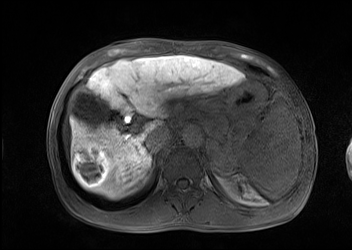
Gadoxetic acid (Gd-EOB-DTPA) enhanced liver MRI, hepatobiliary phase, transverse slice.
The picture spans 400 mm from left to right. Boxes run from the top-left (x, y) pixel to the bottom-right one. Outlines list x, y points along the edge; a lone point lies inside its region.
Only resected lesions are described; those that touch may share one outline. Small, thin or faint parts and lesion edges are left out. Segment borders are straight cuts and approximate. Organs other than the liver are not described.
Segment I is seen at outline 155,120 159,120 161,122 161,123 159,125 156,126 152,130 147,131 145,129 144,126 147,123 148,123 151,121 154,121. Segment III occupies outline 172,55 187,55 218,61 244,73 245,79 214,92 210,91 189,97 168,99 167,116 161,119 139,113 133,107 128,97 115,86 109,65 119,60. Segment IV is seen at outline 101,67 106,67 109,70 117,91 134,109 134,112 131,115 126,116 118,110 112,109 104,100 99,98 87,87 87,80. Segment VII is seen at outline 147,149 153,160 153,174 140,191 127,198 110,199 97,192 88,190 79,183 72,171 71,164. Segment VIII occupies outline 71,114 74,114 89,124 112,122 126,132 136,134 146,132 146,138 142,142 147,148 71,163 71,127 69,124 69,116. The focal liver lesion lies at outline 85,140 94,140 100,143 104,148 109,162 107,179 97,187 83,186 72,171 72,154 78,145, in segments VII and VIII, 56 mm across on this slice.